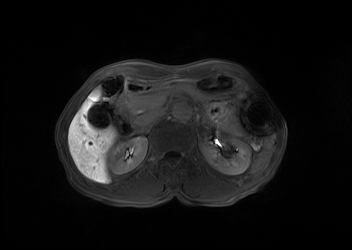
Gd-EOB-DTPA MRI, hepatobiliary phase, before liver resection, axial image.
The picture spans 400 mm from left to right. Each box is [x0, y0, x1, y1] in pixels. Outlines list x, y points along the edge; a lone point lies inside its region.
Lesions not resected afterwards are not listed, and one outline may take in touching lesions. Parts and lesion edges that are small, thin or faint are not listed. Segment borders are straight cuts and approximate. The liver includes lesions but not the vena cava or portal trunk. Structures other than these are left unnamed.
{"liver": "outline 87,98 92,101 92,104 87,112 87,119 90,125 98,130 103,130 111,126 116,132 116,137 112,142 113,145 109,149 105,158 105,168 111,179 110,183 101,183 89,178 78,168 69,151 68,132 70,124", "right back muscle group (paraspinal)": "(143, 186)", "left back muscle group (paraspinal)": "(202, 185)"}